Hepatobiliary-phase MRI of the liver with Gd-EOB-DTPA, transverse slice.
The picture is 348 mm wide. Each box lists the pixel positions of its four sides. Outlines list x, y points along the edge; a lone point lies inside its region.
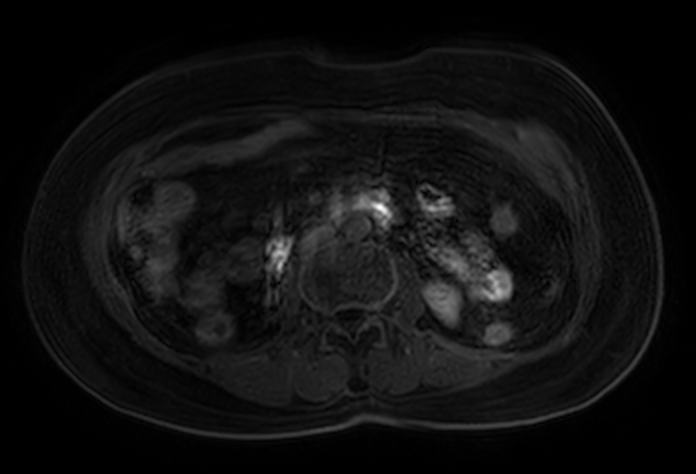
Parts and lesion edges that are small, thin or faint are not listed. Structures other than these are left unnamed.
The right back muscle group (paraspinal) lies at left=224, top=342, right=345, bottom=405. The left back muscle group (paraspinal) lies at left=370, top=338, right=491, bottom=393.